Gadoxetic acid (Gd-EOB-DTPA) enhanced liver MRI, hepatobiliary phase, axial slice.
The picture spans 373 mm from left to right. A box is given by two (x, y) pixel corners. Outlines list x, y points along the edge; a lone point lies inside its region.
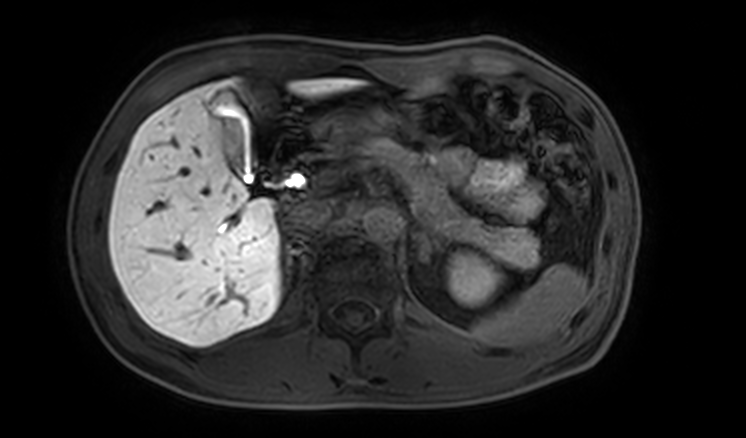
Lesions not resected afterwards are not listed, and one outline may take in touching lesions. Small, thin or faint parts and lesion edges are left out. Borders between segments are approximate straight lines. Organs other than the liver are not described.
Segment 3 lies at outline (310, 78) (353, 78) (354, 80) (363, 78) (367, 85) (363, 89) (336, 91) (327, 95) (300, 95) (295, 91) (290, 91) (286, 85) (294, 80) (309, 80). Segment 4 lies at outline (230, 78) (237, 78) (235, 87) (218, 87) (201, 100) (201, 105) (219, 122) (219, 149) (158, 113) (176, 96) (188, 90). Segment 5 occupies outline (156, 112) (221, 150) (229, 175) (245, 188) (250, 198) (267, 202) (273, 214) (277, 253) (110, 261) (108, 224) (118, 166) (124, 161) (126, 144) (136, 128). Segment 6 lies at outline (252, 254) (277, 254) (279, 299) (275, 309) (255, 327) (203, 347) (174, 343) (142, 323) (112, 267) (130, 262).
No lesion that was later resected is cut by this slice.